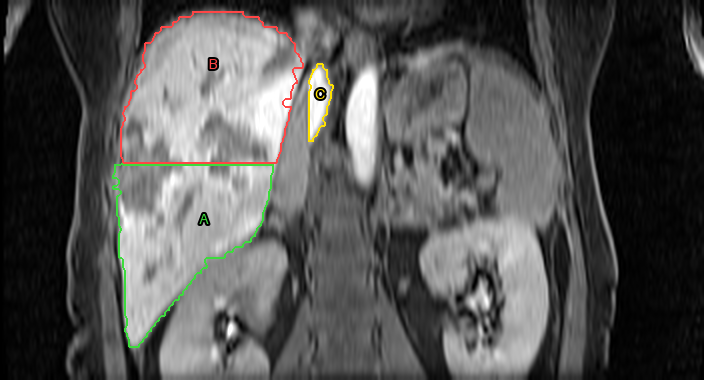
Hepatobiliary-phase MRI of the liver with Gd-EOB-DTPA, coronal reformat, with lettered outlines.
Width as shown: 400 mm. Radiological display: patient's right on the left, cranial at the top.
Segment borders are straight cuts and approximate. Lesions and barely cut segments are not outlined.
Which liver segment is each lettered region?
A: segment V
B: segment VIII
C: segment I